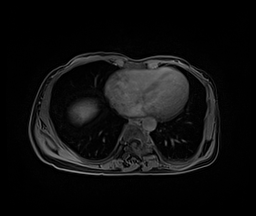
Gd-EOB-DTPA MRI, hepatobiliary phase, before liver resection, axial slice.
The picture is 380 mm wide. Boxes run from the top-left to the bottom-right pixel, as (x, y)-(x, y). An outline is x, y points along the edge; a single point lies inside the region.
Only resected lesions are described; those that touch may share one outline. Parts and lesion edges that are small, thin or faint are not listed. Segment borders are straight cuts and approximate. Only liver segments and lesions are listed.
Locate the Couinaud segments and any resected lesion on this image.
Segment VII: outline (84, 101) (91, 102) (94, 106) (94, 110) (90, 115) (87, 116) (79, 125) (77, 125) (69, 119) (69, 115) (71, 113) (72, 108) (76, 104). Lesion: outline (70, 114) (80, 114) (81, 115) (81, 123) (79, 125) (73, 123) (69, 119), located in segment VII, longest diameter 22 mm here, hypointense relative to the liver.